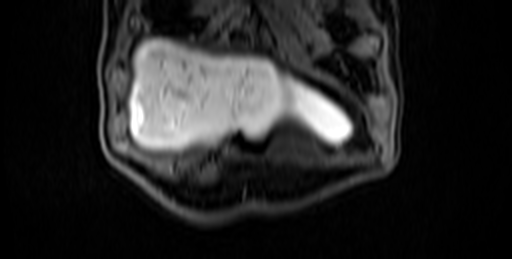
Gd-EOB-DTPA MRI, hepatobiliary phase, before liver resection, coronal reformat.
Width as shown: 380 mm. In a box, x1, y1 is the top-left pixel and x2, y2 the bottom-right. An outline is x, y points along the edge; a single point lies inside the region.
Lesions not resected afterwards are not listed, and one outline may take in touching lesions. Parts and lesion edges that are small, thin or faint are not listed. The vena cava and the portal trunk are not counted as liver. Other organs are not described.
Findings:
- Liver: outline 149,36 168,36 203,53 223,49 269,57 346,109 353,132 345,134 342,145 311,141 315,133 264,133 264,141 254,137 257,144 247,145 234,133 220,141 188,141 192,149 172,153 145,149 130,136 128,114 134,110 126,98 138,87 136,53